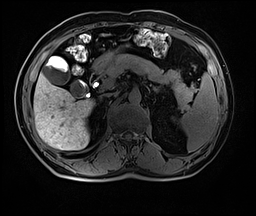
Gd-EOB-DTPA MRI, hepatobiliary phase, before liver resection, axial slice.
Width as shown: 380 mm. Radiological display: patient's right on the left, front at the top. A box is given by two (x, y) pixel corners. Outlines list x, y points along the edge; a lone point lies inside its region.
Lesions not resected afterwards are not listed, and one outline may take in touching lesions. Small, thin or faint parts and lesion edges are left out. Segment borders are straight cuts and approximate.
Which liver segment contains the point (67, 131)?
S6.
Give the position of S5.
Outline (40, 74) (42, 74) (52, 85) (67, 91) (73, 97) (75, 101) (91, 101) (91, 107) (77, 111) (35, 117) (34, 94).
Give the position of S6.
Outline (87, 109) (90, 109) (84, 119) (85, 128) (88, 134) (88, 141) (84, 147) (79, 149) (61, 149) (53, 147) (39, 135) (36, 128) (35, 118) (77, 112).
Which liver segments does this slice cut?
S5 and S6.